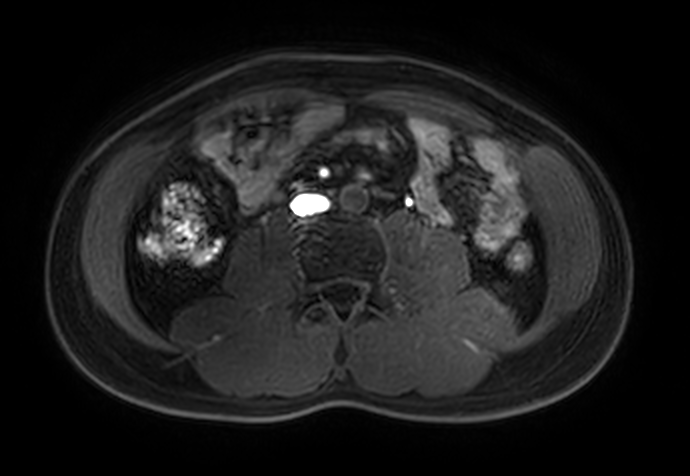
Gadoxetic acid (Gd-EOB-DTPA) enhanced liver MRI, hepatobiliary phase, axial slice.
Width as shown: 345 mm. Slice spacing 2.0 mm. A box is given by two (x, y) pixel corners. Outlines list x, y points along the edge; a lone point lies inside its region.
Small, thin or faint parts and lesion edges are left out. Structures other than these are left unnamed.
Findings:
- Right paraspinal muscle group: outline (282, 318) (287, 318) (285, 325) (290, 330) (325, 328) (333, 336) (331, 367) (313, 391) (299, 395) (224, 393) (200, 375) (198, 360) (202, 354)
- Left paraspinal muscle group: outline (400, 320) (433, 324) (459, 336) (478, 356) (489, 358) (491, 369) (487, 377) (475, 387) (439, 397) (424, 395) (419, 389) (402, 389) (388, 395) (358, 387) (354, 356) (360, 328) (368, 322) (397, 326)